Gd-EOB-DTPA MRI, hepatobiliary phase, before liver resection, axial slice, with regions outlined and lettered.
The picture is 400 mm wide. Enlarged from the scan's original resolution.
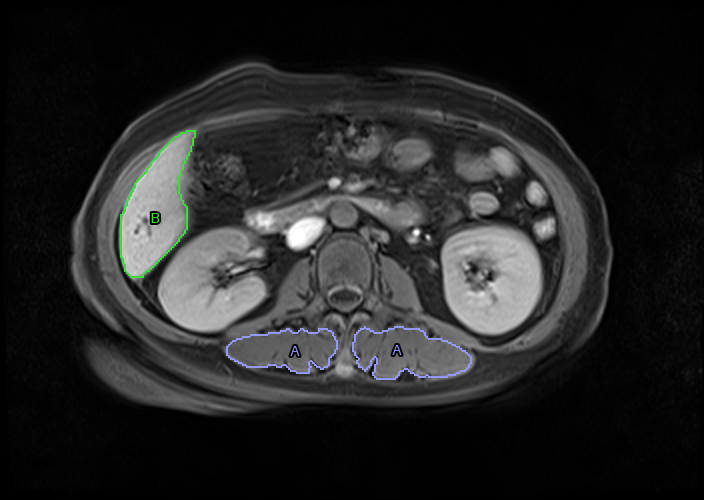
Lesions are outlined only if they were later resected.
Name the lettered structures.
A: back muscle group (paraspinal)
B: liver